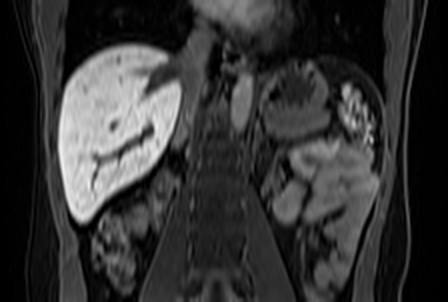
Gd-EOB-DTPA MRI, hepatobiliary phase, before liver resection, coronal reformat.
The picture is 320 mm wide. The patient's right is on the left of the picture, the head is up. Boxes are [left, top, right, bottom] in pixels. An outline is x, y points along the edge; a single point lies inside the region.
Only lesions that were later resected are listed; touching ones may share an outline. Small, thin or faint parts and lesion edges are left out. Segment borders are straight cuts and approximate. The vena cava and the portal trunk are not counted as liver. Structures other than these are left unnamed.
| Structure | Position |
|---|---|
| liver | outline 125,42 136,42 139,46 152,46 154,50 163,51 169,70 173,76 177,76 181,89 175,124 159,158 128,184 122,184 111,192 87,221 78,221 66,200 58,153 58,131 66,85 74,72 92,55 96,55 99,50 107,50 109,46 122,46 |